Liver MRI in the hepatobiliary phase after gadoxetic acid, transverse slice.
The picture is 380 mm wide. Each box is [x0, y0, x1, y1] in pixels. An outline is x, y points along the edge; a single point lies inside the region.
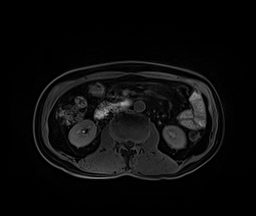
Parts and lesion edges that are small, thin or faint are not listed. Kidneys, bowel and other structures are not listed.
Right paraspinal musculature: [81, 149, 124, 173]. The left paraspinal musculature is seen at [132, 153, 175, 172].